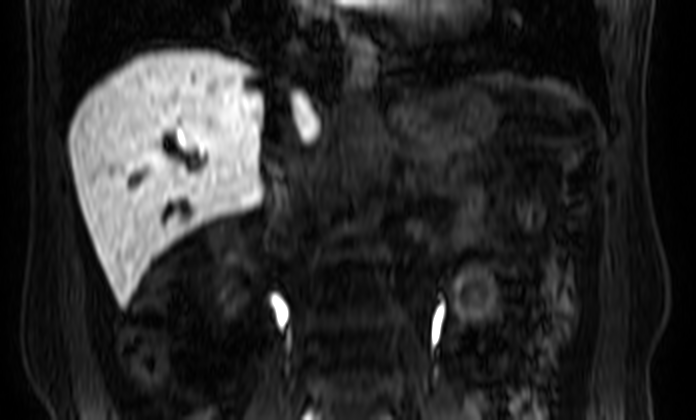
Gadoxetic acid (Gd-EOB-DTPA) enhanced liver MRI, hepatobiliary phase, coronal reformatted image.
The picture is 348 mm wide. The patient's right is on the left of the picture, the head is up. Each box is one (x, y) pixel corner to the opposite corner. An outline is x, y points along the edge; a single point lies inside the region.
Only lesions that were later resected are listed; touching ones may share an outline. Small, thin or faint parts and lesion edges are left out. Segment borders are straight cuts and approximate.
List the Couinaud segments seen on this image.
Segments 1, 5 and 8.
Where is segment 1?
Outline 297,88 302,88 311,97 313,105 311,110 317,113 315,118 321,125 313,137 317,142 309,145 312,151 302,142 298,134 298,125 292,118 294,106 292,93.
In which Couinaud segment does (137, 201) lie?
Segment 5.